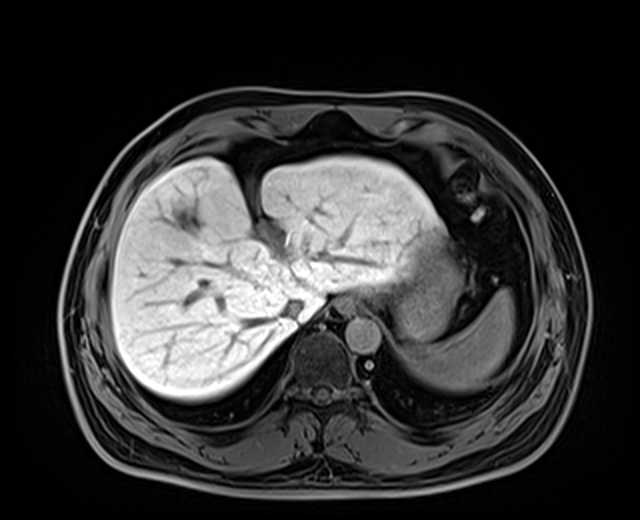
Preoperative liver MRI, hepatobiliary phase (gadoxetate), axial image.
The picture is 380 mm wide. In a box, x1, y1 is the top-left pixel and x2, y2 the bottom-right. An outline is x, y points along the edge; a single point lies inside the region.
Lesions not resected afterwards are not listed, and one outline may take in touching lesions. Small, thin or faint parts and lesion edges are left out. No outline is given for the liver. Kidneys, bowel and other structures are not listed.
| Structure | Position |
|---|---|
| spleen | outline 502,296 511,300 511,339 507,340 501,359 485,377 476,379 473,385 452,385 438,381 412,363 412,352 441,352 461,342 484,321 |